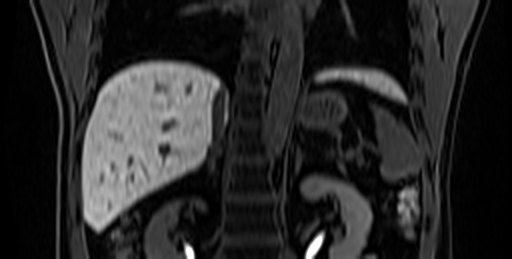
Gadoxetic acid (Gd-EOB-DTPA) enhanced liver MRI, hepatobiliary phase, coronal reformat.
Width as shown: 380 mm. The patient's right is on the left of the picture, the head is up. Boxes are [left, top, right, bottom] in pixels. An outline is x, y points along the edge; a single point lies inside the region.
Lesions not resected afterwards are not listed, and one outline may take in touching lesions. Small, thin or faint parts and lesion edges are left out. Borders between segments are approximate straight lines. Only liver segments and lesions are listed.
Located structures:
- Couinaud segment II: outline 326,69 377,69 379,73 388,73 391,81 399,82 397,87 403,90 405,99 393,100 390,96 383,96 356,80 321,80 318,74 324,73
- Couinaud segment VI: outline 85,145 159,146 161,154 168,154 172,146 205,146 205,160 194,169 165,181 159,189 153,189 151,193 137,197 133,205 110,218 105,229 97,234 88,225 82,205 82,159
- Couinaud segment VII: outline 142,61 183,61 185,65 195,65 197,69 203,69 215,78 217,91 213,98 213,120 206,145 86,144 90,114 100,90 120,69 140,65
This slice passes through no resected lesion.